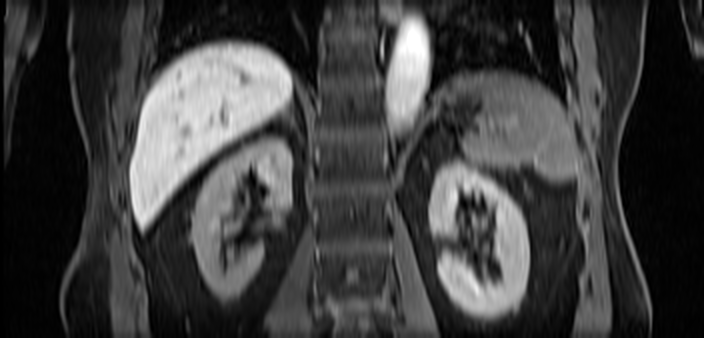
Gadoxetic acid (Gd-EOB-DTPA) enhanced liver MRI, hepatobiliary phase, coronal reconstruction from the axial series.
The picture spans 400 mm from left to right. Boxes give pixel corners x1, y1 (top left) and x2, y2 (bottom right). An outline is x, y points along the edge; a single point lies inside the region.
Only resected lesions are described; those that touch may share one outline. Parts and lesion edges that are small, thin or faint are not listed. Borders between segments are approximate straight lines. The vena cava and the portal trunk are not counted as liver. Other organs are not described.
{"liver": "outline 215,42 252,42 255,48 265,48 280,58 291,75 289,104 262,126 251,126 233,136 220,152 199,163 167,196 147,230 141,231 130,199 130,159 138,141 142,101 156,83 156,75 168,69 175,58 184,58 196,48 212,48", "spleen": "outline 473,74 508,74 511,79 526,79 550,95 567,128 573,172 564,179 547,179 520,157 505,157 502,163 466,157 466,138 478,132 486,120 476,94 458,93"}
This slice passes through no resected lesion.